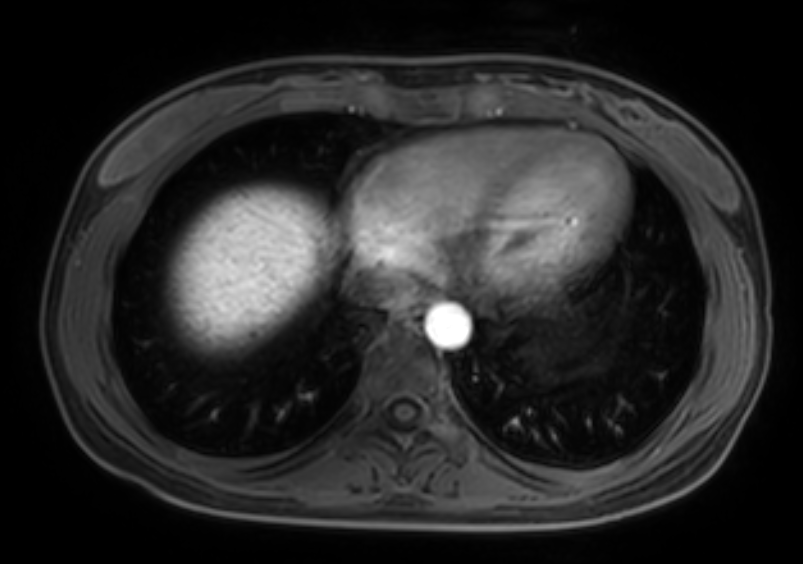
Hepatobiliary-phase MRI of the liver with Gd-EOB-DTPA, axial slice.
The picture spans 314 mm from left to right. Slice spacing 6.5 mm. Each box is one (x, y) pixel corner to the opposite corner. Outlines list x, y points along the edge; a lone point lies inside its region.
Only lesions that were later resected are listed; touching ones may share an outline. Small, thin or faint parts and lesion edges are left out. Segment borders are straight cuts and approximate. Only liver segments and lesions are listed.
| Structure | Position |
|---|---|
| segment IV | outline 260,190 275,190 284,192 298,198 303,202 312,211 317,221 318,233 315,238 289,220 254,192 |
| segment VII | outline 284,300 295,300 275,320 240,339 224,343 212,343 200,338 186,321 181,308 |
| segment VIII | outline 249,193 314,239 311,282 297,299 181,307 176,270 190,234 214,206 |